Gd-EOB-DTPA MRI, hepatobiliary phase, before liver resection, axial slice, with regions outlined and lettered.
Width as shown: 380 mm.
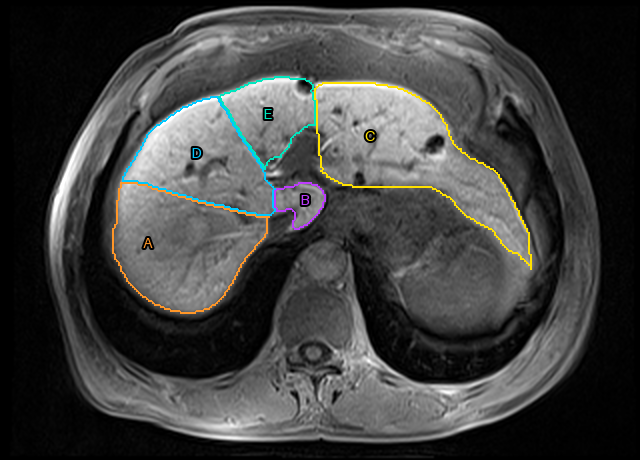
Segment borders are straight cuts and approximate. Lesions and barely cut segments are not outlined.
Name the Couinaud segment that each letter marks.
A: Couinaud segment VII
B: Couinaud segment I
C: Couinaud segment II
D: Couinaud segment VIII
E: Couinaud segment IV